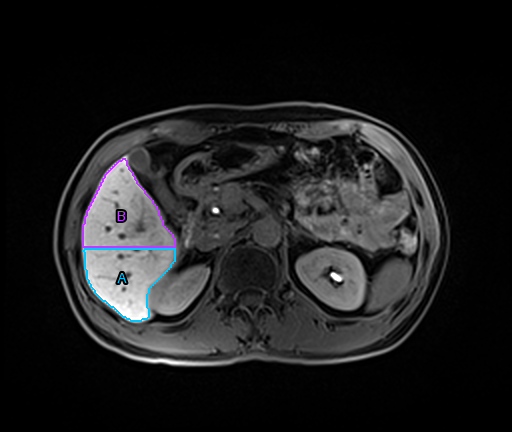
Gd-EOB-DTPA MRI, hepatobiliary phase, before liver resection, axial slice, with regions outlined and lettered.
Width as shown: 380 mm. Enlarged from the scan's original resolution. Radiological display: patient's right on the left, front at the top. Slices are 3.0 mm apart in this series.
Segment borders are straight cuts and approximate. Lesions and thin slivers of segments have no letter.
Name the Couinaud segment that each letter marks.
A: segment VI
B: segment V